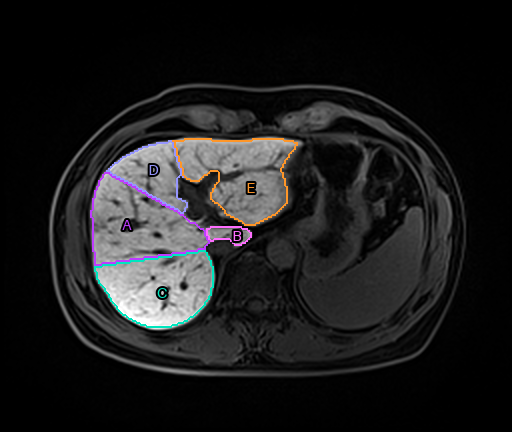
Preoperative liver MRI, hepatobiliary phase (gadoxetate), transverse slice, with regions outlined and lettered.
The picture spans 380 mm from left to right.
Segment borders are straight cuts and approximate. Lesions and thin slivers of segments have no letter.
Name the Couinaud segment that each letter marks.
A: segment VIII
B: segment I
C: segment VII
D: segment IV
E: segment III